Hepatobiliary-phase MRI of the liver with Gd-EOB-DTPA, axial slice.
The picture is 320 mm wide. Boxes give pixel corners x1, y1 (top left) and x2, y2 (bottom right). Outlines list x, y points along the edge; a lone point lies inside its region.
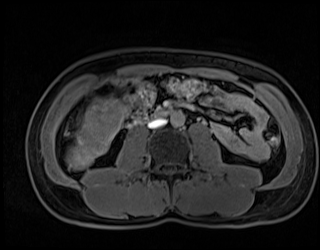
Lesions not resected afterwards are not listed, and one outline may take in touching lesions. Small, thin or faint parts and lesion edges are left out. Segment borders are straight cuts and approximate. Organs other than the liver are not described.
Anatomy and findings:
- Segment 5: x1=74 y1=95 x2=131 y2=142
- Segment 6: x1=66 y1=142 x2=110 y2=170
- Liver lesion: outline 110,95 127,102 131,107 131,112 122,120 121,126 112,137 104,153 96,156 90,165 81,170 71,169 66,161 66,149 74,145 74,134 80,126 85,111 95,97 105,99; in segment 5, partly also segment 6; longest diameter 88 mm here